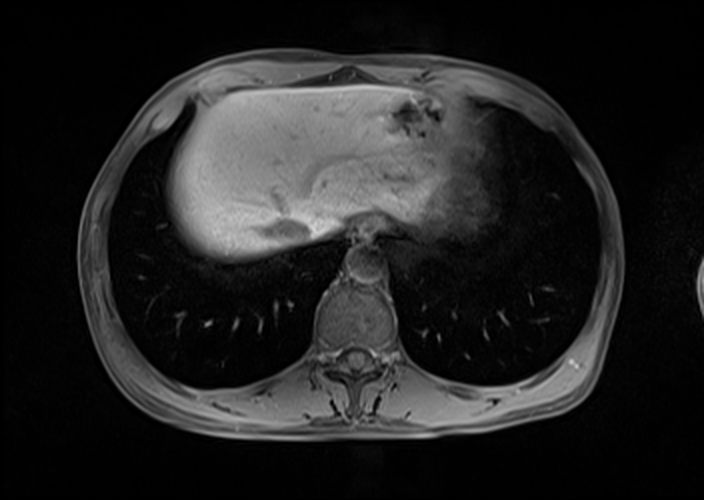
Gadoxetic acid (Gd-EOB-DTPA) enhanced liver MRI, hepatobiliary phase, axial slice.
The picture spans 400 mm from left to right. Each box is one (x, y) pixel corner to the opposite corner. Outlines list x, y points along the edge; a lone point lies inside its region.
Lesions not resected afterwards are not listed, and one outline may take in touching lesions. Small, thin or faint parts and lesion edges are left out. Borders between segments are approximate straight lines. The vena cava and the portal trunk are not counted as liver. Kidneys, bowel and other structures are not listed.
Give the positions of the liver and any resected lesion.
The liver is seen at (176, 84) to (423, 257).